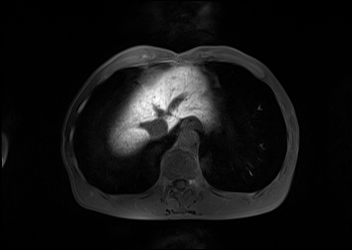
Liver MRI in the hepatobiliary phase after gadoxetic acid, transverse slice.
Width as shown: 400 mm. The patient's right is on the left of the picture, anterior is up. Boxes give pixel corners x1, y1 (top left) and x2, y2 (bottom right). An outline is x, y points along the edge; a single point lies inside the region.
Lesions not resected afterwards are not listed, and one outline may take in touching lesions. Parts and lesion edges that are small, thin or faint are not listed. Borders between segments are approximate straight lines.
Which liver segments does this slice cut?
S1, S2, S4, S7 and S8.
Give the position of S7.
x1=111 y1=124 x2=148 y2=153.
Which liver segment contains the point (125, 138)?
S7.
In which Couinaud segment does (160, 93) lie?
S4.
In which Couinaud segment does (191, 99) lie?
S2.